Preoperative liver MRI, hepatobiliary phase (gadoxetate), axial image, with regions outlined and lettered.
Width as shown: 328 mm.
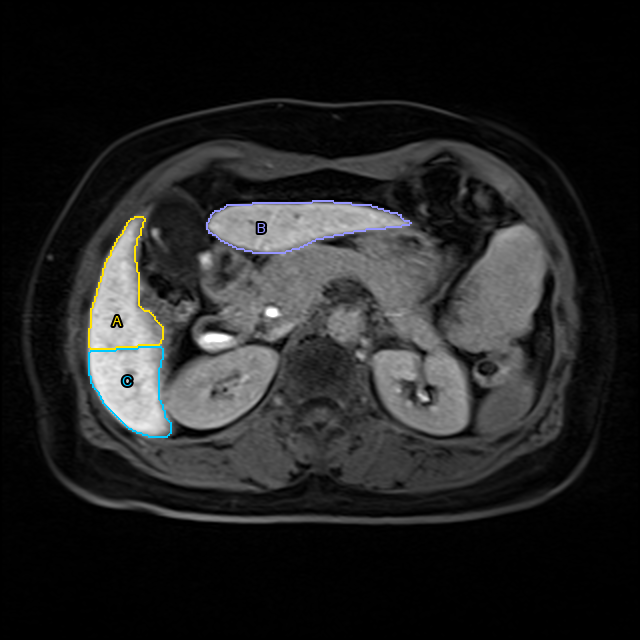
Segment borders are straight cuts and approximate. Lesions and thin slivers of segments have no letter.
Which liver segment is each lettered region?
A: segment V (right anterior section, inferior)
B: segment III (left lateral section, inferior)
C: segment VI (right posterior section, inferior)